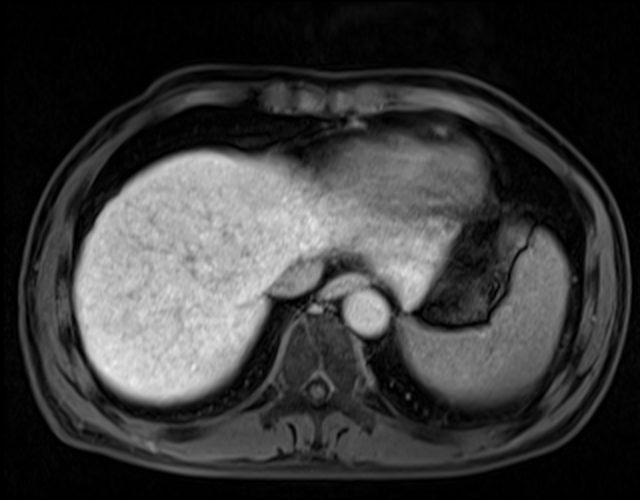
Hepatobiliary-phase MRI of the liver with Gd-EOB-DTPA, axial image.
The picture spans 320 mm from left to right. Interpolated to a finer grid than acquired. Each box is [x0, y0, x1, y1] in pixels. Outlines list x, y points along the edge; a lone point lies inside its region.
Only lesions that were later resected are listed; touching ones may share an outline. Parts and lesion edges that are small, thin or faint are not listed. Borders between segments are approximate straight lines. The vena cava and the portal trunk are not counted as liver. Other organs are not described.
Liver: [74, 148, 459, 397]. The spleen occupies outline 540,234 563,258 565,291 553,347 535,377 491,399 454,397 430,383 406,353 402,324 446,336 487,330 506,307 514,272.